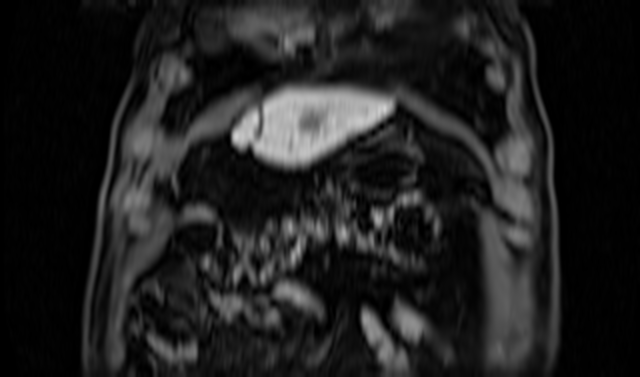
Gd-EOB-DTPA MRI, hepatobiliary phase, before liver resection, coronal reformat.
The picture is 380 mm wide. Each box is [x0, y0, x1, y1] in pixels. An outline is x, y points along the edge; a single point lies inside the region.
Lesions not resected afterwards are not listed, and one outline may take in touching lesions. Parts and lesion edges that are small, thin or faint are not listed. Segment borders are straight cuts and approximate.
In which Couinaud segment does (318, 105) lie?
S2.
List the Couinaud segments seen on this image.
S2, S3 and S4.
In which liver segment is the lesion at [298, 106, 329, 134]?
S2, extending into S3.
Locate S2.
Outline 307,82 311,88 366,88 369,94 388,94 393,107 389,122 275,123 275,118 280,118 302,98.